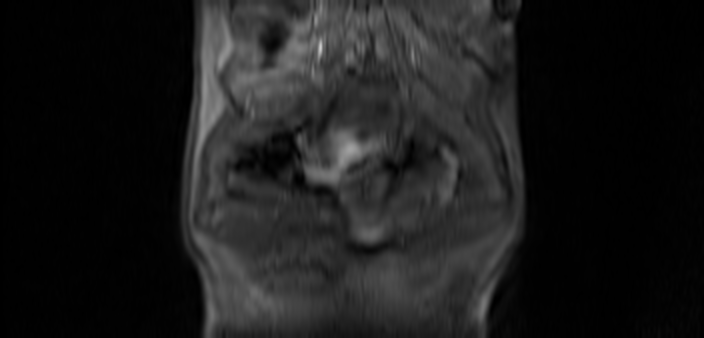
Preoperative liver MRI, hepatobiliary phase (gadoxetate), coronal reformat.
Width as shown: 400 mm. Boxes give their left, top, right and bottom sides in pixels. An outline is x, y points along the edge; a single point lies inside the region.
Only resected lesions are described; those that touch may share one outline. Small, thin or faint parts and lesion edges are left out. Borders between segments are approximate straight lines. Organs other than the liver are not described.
Findings:
- Segment III: (342, 137)
No resected lesion lies on this slice.